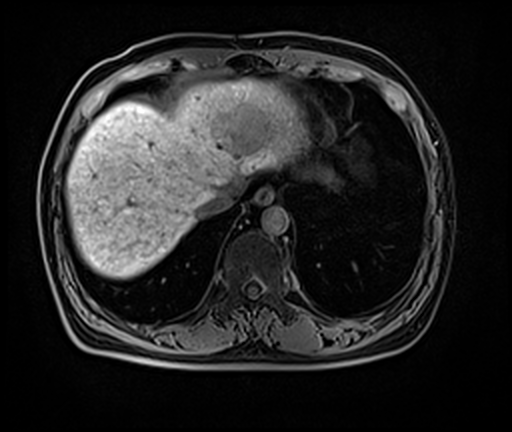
Gadoxetic acid (Gd-EOB-DTPA) enhanced liver MRI, hepatobiliary phase, axial slice.
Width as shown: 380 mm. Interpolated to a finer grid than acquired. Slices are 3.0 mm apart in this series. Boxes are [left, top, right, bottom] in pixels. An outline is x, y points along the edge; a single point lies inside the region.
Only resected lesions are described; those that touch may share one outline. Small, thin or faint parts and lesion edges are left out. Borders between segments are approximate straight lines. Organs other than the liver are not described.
Located structures:
- Segment II: outline 240,80 257,80 279,86 303,114 307,143 291,161 230,177 216,143 216,126 208,84
- Segment IV: outline 200,84 209,86 215,143 229,176 229,179 215,191 154,171 121,153 82,139 102,114 122,102 135,102 156,112 167,112 178,103 184,92
- Segment VII: outline 190,216 195,220 193,225 181,234 175,245 153,265 129,277 110,277 96,271 84,259 80,249 82,244 141,232
- Segment VIII: outline 82,140 121,154 154,172 205,188 213,192 213,195 189,217 78,245 68,199 68,172
- Lesion: outline 244,104 257,104 265,110 267,137 255,153 243,159 236,159 223,147 214,143 210,135 210,124 218,114 235,114; located in segment II; 45 mm across on this slice; hypointense relative to the liver